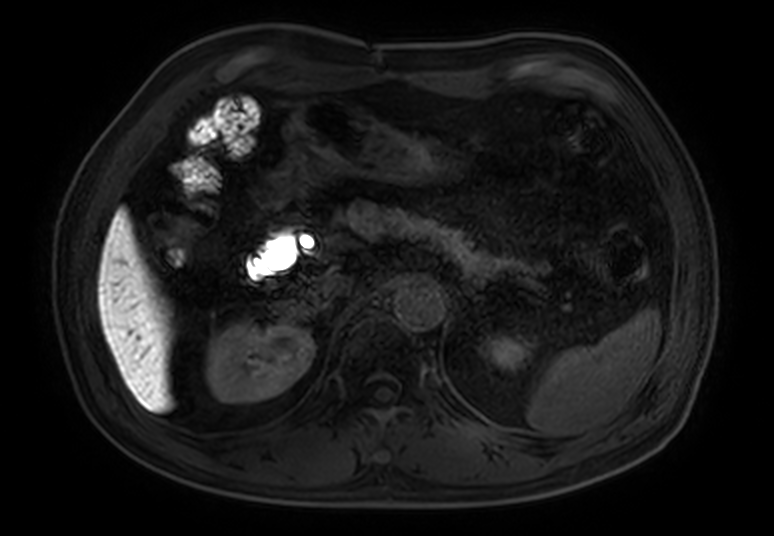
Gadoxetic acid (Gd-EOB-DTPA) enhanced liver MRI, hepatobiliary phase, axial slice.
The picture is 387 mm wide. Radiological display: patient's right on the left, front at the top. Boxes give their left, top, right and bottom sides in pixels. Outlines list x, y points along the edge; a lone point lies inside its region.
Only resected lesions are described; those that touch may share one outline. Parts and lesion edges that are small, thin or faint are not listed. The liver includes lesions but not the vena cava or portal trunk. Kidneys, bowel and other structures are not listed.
Located structures:
- Liver: left=96, top=208, right=171, bottom=411
- Spleen: outline (650, 306) (659, 310) (659, 333) (629, 399) (611, 417) (600, 419) (587, 429) (572, 431) (571, 435) (536, 429) (528, 419) (528, 402) (530, 390) (540, 381) (542, 372) (560, 354) (599, 346) (608, 334) (623, 328)
This slice passes through no resected lesion.